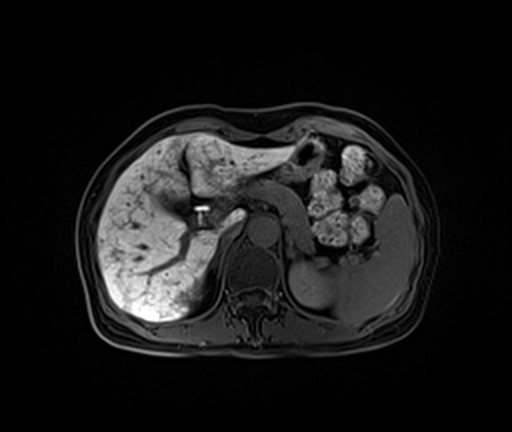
Gadoxetic acid (Gd-EOB-DTPA) enhanced liver MRI, hepatobiliary phase, axial image.
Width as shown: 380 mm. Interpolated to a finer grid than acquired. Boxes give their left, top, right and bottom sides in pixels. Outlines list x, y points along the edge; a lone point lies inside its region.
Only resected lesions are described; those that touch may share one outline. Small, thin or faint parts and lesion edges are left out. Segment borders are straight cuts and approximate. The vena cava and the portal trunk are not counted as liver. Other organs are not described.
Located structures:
- Liver: outline (186, 134) (209, 134) (242, 148) (293, 151) (273, 167) (240, 175) (204, 195) (194, 191) (186, 146) (179, 150) (177, 171) (185, 191) (160, 193) (155, 199) (183, 224) (180, 256) (200, 232) (213, 232) (217, 241) (201, 277) (181, 298) (183, 313) (150, 321) (112, 299) (98, 251) (98, 226) (126, 168) (154, 144) and outline (238, 208) (245, 212) (243, 219) (241, 221) (238, 221) (237, 223) (234, 223) (233, 225) (224, 225) (224, 220) (228, 217) (228, 214) (230, 212) (233, 212) (234, 210) (237, 210)
- Spleen: outline (392, 196) (397, 196) (403, 204) (413, 238) (405, 277) (391, 301) (383, 309) (363, 319) (344, 319) (334, 309) (334, 278) (353, 272) (372, 261) (374, 254) (380, 249) (378, 230)
- Hepatic lesion: outline (112, 248) (121, 248) (122, 250) (125, 250) (125, 253) (121, 256) (119, 261) (116, 261) (110, 255) (110, 250); located in Couinaud segment V; measuring 12 mm on this slice; hypointense relative to the liver